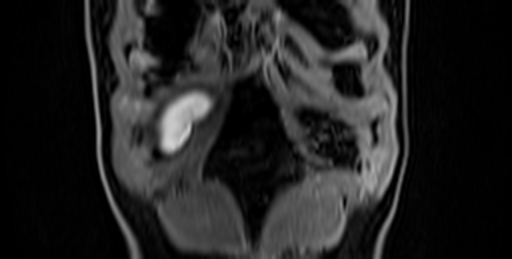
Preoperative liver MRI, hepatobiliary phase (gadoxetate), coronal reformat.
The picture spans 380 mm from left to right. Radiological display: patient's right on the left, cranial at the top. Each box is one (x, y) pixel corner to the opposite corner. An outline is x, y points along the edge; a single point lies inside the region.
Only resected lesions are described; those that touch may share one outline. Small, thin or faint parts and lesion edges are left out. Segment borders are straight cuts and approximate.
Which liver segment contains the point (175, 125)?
Segment 4.
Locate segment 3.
Outline 198,97 206,97 209,102 209,108 203,116 192,116.
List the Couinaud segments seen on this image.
Segments 3 and 4.
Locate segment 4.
Outline 187,93 197,94 189,122 189,132 183,138 179,148 169,153 167,149 162,148 160,122 168,106.